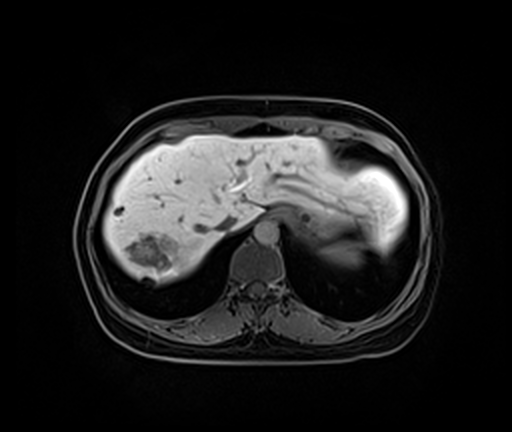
Hepatobiliary-phase MRI of the liver with Gd-EOB-DTPA, transverse slice.
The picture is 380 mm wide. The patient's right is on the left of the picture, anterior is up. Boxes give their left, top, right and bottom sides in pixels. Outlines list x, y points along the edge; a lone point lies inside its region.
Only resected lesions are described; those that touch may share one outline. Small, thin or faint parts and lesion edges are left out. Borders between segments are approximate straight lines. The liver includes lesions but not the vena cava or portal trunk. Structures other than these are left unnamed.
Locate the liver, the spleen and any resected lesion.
The liver occupies left=104, top=134, right=405, bottom=287. Spleen: left=330, top=242, right=359, bottom=265. The focal liver lesion lies at left=124, top=230, right=177, bottom=287, in segment VII, 43 mm across on this slice, hypointense relative to the liver.